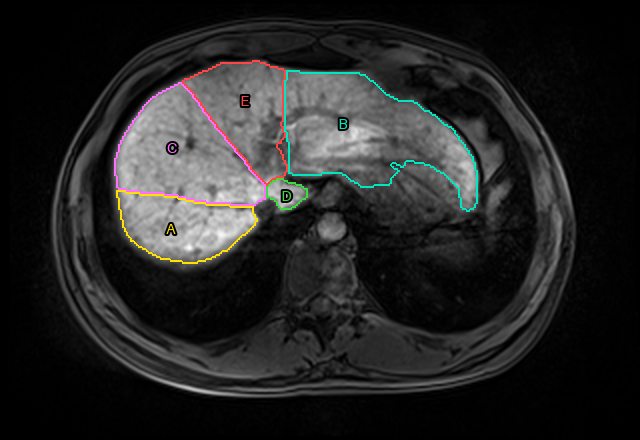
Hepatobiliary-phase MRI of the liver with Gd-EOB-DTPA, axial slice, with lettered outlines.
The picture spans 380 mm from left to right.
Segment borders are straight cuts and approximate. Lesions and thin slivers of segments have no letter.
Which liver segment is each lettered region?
A: segment VII
B: segment II
C: segment VIII
D: segment I
E: segment IV